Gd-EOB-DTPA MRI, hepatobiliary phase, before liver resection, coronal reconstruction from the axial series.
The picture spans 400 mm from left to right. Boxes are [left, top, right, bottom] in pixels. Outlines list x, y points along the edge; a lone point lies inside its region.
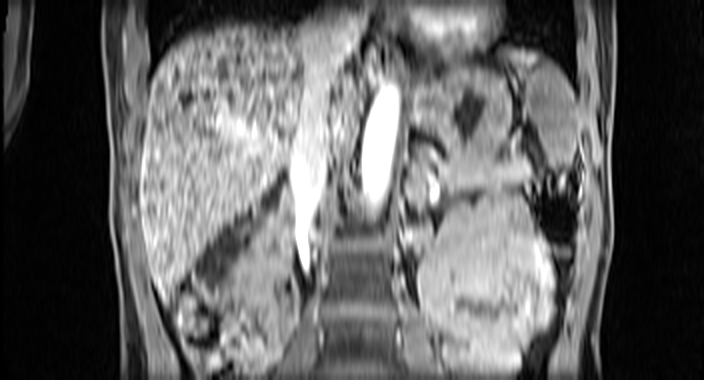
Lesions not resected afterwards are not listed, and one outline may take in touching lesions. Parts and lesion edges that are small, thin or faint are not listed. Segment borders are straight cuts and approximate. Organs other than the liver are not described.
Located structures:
- S1: (342, 115)
- S5: [140, 132, 291, 305]
- S8: [146, 26, 301, 131]
This slice passes through no resected lesion.